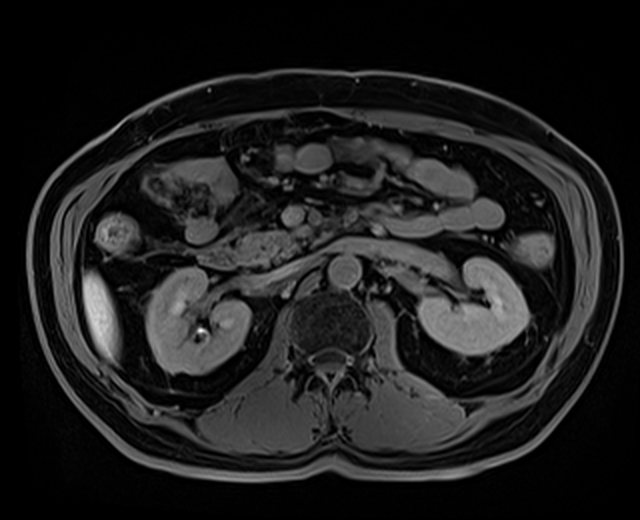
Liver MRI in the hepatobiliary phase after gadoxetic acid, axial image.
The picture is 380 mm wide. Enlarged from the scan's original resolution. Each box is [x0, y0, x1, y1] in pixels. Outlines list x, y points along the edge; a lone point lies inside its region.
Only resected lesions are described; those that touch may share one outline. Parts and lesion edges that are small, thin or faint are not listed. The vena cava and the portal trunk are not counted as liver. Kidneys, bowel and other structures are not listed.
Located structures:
- Liver: outline 88,274 101,280 111,306 115,320 113,355 106,355 98,347 94,336 90,335 90,324 84,309 84,278
- Right paraspinal musculature: outline 280,380 293,382 295,389 289,396 292,402 304,392 317,392 323,398 323,427 314,427 311,439 305,445 281,451 242,451 210,441 198,427 198,420 206,412
- Left paraspinal musculature: outline 372,382 391,386 412,398 457,404 463,410 465,425 455,435 419,449 360,447 352,441 350,432 338,423 336,400 346,392 359,392 369,400
No resected lesion lies on this slice.